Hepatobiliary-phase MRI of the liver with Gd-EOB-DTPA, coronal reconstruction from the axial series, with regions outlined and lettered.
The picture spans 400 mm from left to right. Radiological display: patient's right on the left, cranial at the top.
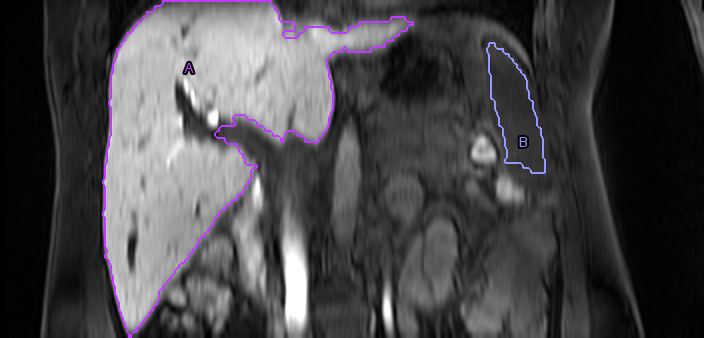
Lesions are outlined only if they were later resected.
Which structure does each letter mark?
A: liver
B: spleen